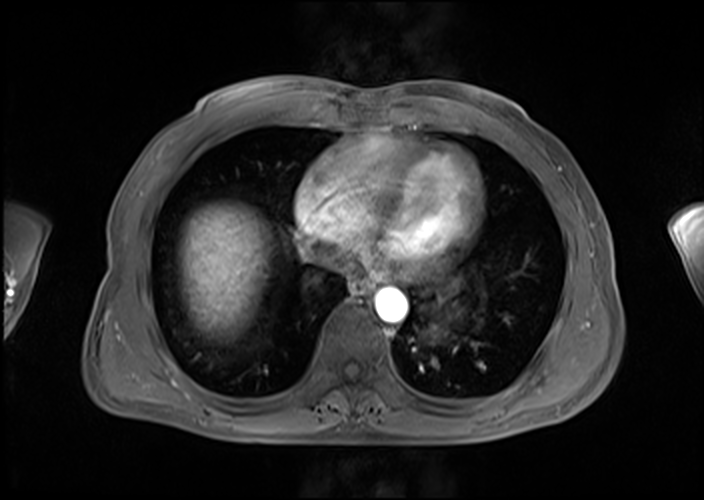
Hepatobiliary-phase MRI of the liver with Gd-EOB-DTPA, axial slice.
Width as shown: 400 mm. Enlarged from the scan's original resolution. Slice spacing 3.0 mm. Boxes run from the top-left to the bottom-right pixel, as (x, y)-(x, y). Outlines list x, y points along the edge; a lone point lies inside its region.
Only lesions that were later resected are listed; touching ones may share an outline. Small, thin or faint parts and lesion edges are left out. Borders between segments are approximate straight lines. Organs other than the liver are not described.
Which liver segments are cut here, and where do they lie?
Segment VII is seen at outline (254, 274) (259, 274) (255, 297) (247, 315) (233, 331) (222, 333) (202, 327) (198, 323) (192, 309) (194, 298) (228, 282). Segment VIII occupies outline (216, 206) (239, 210) (257, 224) (265, 248) (263, 267) (259, 273) (228, 281) (192, 299) (184, 277) (186, 232) (196, 214).